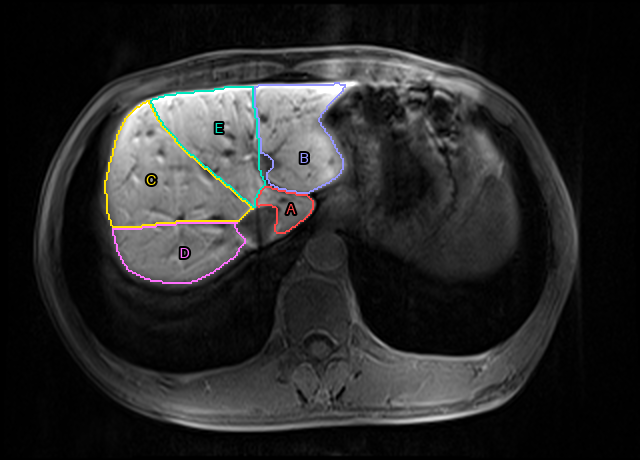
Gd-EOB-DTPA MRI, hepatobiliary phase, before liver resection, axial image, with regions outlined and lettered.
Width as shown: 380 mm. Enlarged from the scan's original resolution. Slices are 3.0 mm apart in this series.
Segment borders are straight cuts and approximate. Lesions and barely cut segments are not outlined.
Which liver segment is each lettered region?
A: segment I
B: segment II
C: segment VIII
D: segment VII
E: segment IV